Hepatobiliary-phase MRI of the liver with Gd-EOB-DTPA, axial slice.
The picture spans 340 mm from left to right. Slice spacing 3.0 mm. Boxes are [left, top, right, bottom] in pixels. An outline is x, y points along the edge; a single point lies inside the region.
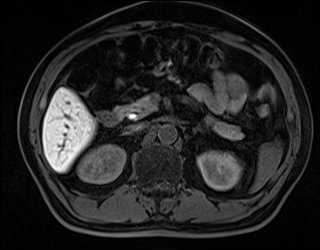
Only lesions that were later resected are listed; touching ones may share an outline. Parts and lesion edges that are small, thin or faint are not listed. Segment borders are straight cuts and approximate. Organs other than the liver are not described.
Segment V (right anterior section, inferior) is seen at outline 60,86 68,88 82,101 96,125 95,131 43,131 45,114 55,91. Segment VI (right posterior section, inferior) occupies outline 42,132 95,132 95,134 70,167 64,173 60,173 52,168 45,156.